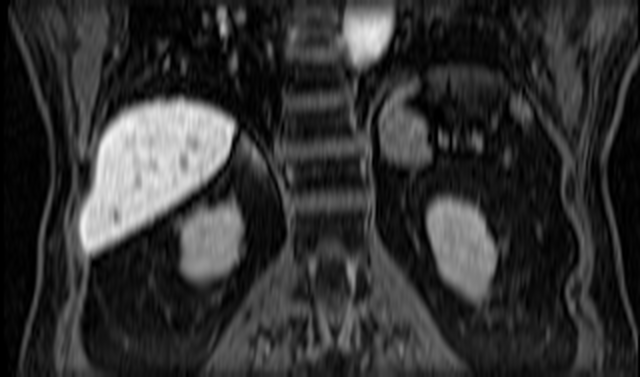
Preoperative liver MRI, hepatobiliary phase (gadoxetate), coronal reformat.
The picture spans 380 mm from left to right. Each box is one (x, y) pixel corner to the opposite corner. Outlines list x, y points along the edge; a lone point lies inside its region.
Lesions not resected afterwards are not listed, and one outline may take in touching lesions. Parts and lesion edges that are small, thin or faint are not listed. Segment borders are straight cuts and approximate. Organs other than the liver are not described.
Segment 6 occupies outline 99,153 226,153 227,157 223,169 211,178 207,187 191,193 172,211 163,211 146,229 139,229 126,241 109,246 106,252 85,252 78,225 88,204 86,195 94,187 92,178. Segment 7 lies at outline 151,100 196,100 199,106 218,106 221,112 230,112 235,128 228,153 100,152 102,136 108,134 108,125 121,112 128,112 131,106 148,106.